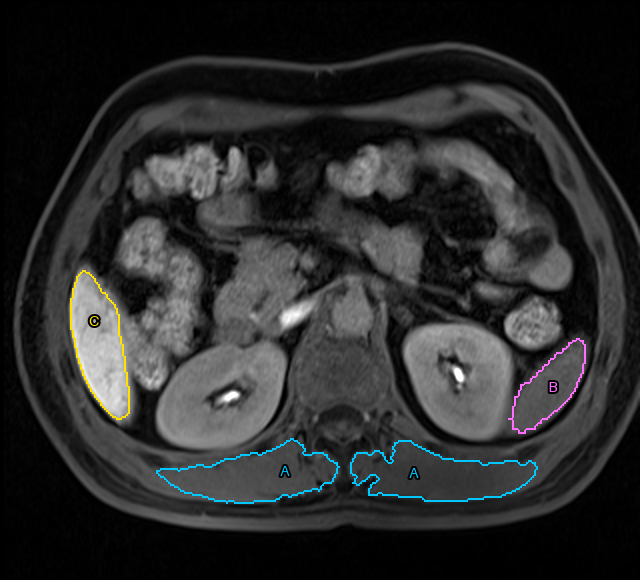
Gadoxetic acid (Gd-EOB-DTPA) enhanced liver MRI, hepatobiliary phase, axial slice, with lettered outlines.
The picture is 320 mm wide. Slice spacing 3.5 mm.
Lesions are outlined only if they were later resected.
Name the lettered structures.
A: paraspinal muscle group (erector spinae)
B: spleen
C: liver